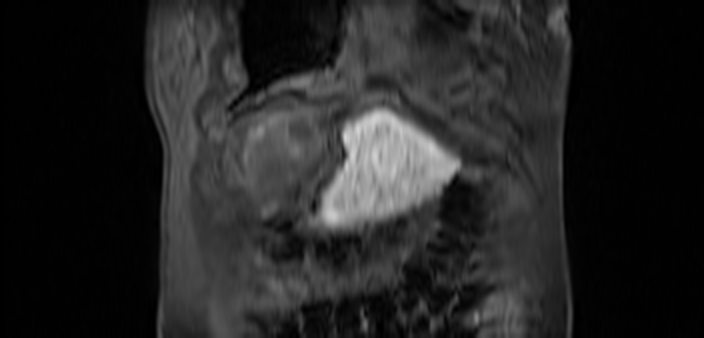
Gadoxetic acid (Gd-EOB-DTPA) enhanced liver MRI, hepatobiliary phase, coronal reconstruction from the axial series.
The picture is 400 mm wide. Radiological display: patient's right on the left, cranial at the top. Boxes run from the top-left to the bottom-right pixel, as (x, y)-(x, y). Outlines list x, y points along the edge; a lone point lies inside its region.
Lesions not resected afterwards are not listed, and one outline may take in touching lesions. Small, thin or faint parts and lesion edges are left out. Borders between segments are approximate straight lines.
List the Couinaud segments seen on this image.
Segments II, III and IV.
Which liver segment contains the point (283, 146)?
Segment IV.
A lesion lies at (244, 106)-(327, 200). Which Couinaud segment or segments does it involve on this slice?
Segment IV.
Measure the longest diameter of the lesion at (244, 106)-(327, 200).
About 57 mm.
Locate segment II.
(362, 111)-(403, 120).